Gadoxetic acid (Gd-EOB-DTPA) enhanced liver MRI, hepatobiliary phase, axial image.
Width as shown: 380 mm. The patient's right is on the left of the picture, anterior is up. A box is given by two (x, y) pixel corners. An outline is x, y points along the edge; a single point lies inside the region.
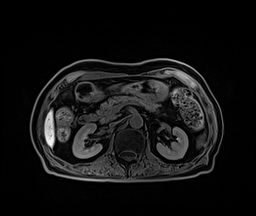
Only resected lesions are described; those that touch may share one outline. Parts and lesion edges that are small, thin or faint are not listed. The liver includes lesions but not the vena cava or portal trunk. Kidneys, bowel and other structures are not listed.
Liver: outline (50, 111) (52, 112) (52, 127) (53, 128) (53, 143) (51, 146) (48, 144) (45, 136) (45, 120). The spleen is seen at outline (203, 133) (205, 134) (205, 139) (204, 140) (202, 145) (199, 148) (197, 148) (197, 147) (196, 146) (196, 140) (197, 139) (197, 138). The right paraspinal muscle group is seen at outline (104, 158) (112, 159) (117, 164) (117, 165) (122, 169) (123, 175) (86, 174) (77, 170) (77, 168) (83, 166) (92, 166). The left paraspinal muscle group lies at outline (143, 159) (152, 162) (155, 164) (158, 164) (160, 167) (177, 166) (178, 169) (169, 174) (156, 174) (155, 175) (133, 174) (133, 170) (137, 168).